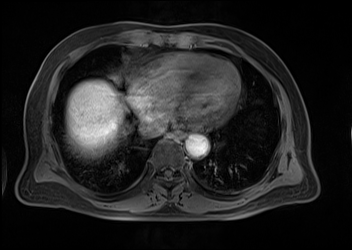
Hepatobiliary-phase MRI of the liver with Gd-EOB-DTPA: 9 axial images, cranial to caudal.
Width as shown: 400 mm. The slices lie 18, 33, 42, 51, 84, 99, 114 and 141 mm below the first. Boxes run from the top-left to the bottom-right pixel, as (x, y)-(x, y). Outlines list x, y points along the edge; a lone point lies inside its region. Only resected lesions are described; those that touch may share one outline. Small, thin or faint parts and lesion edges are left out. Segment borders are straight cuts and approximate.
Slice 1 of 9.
Shows Couinaud segments IV, VII and VIII.
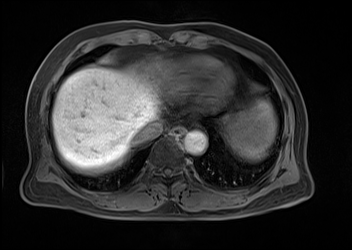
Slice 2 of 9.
Shows Couinaud segments II, IV, VII and VIII.
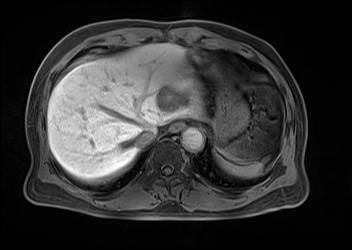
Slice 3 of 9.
Shows Couinaud segments II, IV, VII and VIII. Lesion at (156, 85)-(189, 111), located in Couinaud segment II, 40 mm across on this slice, hypointense to the surrounding liver.
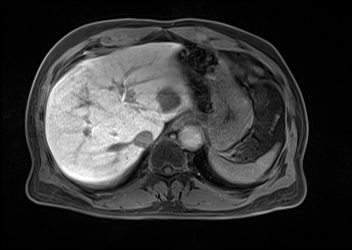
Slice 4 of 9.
Shows Couinaud segments I, II, IV, VII and VIII. Lesion at (156, 87)-(180, 112), in Couinaud segment II, longest diameter 30 mm here, hypointense relative to the liver.
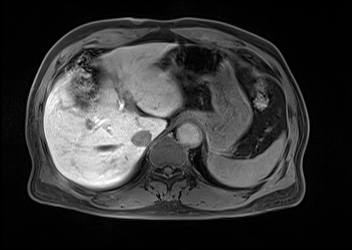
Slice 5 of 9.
Shows Couinaud segments I, II, IV, VII and VIII.
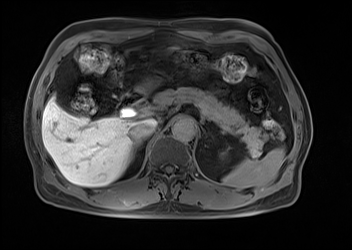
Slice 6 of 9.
Shows Couinaud segments V and VI.
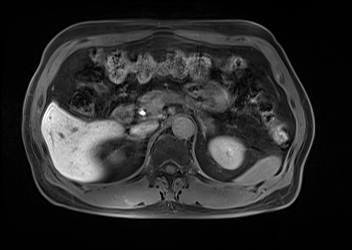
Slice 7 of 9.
Shows Couinaud segments V and VI.
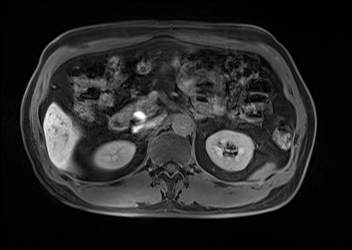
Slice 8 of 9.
Shows the liver.
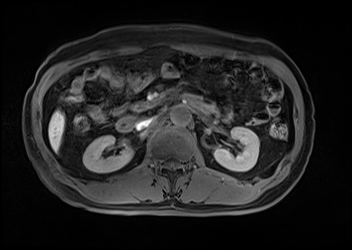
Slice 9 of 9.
Shows the liver.
Overall: lesion in Couinaud segment II, up to 40 mm across; later resected. Histology of the resected specimen: intrahepatic cholangiocarcinoma. Pathology of the surrounding liver: fibrosis or cirrhosis.